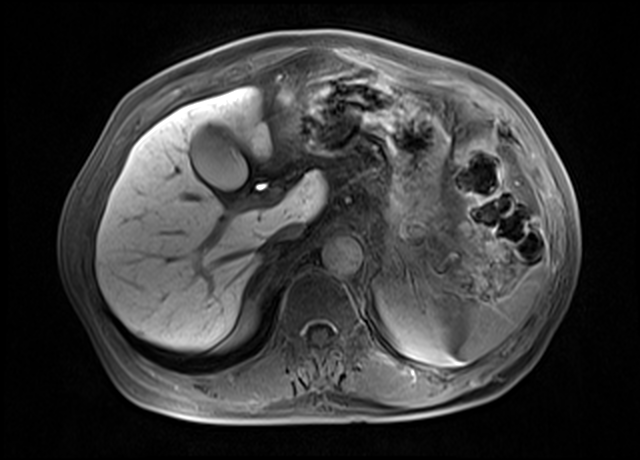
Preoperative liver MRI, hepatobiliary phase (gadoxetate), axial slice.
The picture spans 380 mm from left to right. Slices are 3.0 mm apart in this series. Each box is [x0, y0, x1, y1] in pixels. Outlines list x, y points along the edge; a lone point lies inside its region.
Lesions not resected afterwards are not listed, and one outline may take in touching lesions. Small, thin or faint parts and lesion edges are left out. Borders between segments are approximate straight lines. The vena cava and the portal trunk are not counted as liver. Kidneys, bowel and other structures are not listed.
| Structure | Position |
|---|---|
| liver | outline 240,88 257,96 269,149 256,153 223,121 208,121 189,136 191,171 223,210 209,237 217,240 234,216 275,208 314,170 325,182 323,205 311,219 280,225 253,248 233,325 221,339 201,349 170,347 132,331 108,303 96,269 100,224 146,132 184,106 |
| spleen | outline 538,262 545,264 543,281 523,323 493,349 484,351 475,359 460,361 458,350 466,341 466,304 499,304 |
| lesion | outline 284,88 289,88 289,91 293,94 291,103 286,103 285,101 280,101 278,99 278,92; lying in Couinaud segment III; longest diameter 10 mm here |